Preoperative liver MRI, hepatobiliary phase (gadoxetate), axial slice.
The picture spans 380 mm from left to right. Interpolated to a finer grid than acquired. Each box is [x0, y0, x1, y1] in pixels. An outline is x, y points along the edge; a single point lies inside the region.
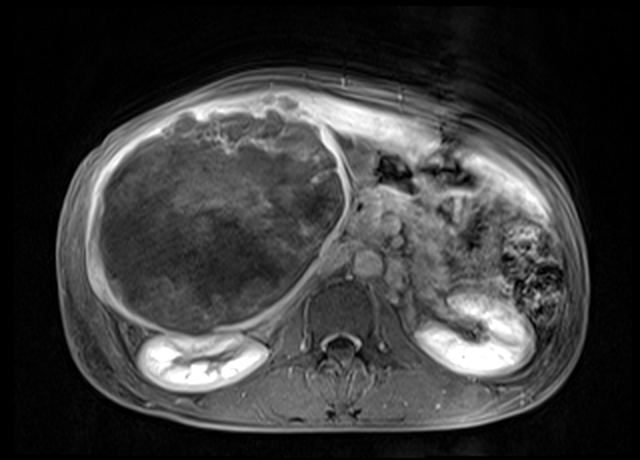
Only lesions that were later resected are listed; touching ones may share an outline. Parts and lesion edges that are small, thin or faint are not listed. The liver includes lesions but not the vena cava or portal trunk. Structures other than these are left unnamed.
The liver occupies outline 256,88 329,92 364,110 443,132 445,143 431,157 416,161 414,169 377,143 372,145 335,125 331,128 347,164 343,227 317,277 275,317 245,327 214,329 201,337 162,331 126,317 98,297 86,275 88,214 94,203 96,178 134,136 167,122 192,104 and outline 470,138 481,138 499,146 525,168 547,194 555,221 548,221 527,203 501,193 476,189 454,165 458,144. Right paraspinal musculature: (288, 397). The left paraspinal musculature occupies outline 404,372 441,376 472,388 481,388 489,394 489,401 475,413 441,419 364,419 354,409 350,399 352,378 367,374 373,378 373,385 377,388 384,378. The focal liver lesion occupies outline 270,92 295,96 319,122 345,188 341,221 301,281 249,321 190,337 134,317 114,301 90,255 102,180 140,140 172,118 195,112 198,120 205,120 212,110 259,104, 162 mm across on this slice, hypointense to the surrounding liver.